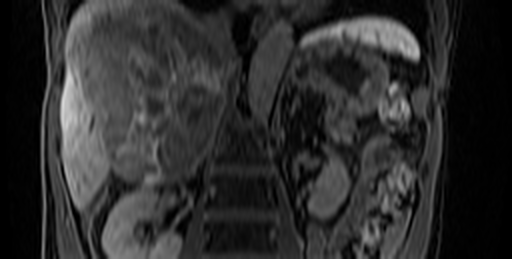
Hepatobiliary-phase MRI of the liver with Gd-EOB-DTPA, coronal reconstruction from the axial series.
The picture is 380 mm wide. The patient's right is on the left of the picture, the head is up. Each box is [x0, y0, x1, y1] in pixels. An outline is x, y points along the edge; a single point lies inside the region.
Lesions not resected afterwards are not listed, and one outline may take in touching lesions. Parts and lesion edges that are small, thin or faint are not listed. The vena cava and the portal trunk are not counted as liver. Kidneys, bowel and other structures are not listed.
Located structures:
- Liver: outline 84,0 179,0 201,17 203,31 209,33 217,49 227,53 225,95 229,99 223,102 225,116 207,156 197,159 199,168 196,173 189,173 186,181 135,185 113,169 91,195 87,209 80,209 66,180 60,94 66,83 70,21 and outline 355,16 388,16 390,20 404,24 407,31 419,41 419,59 409,60 407,56 397,56 395,52 381,48 379,44 361,44 354,35 351,39 334,39 329,35 327,39 319,39 316,44 300,43 303,32 311,32 313,28 325,28 327,24 335,24 337,20 353,20
- Spleen: outline 417,89 427,90 427,104 425,106 425,116 418,116 414,108 412,94
- Focal liver lesion: outline 107,8 194,12 201,35 229,57 215,140 176,181 135,185 112,168 104,148 100,122 108,110 96,108 82,83 78,41 92,31 94,13; 139 mm across on this slice; hypointense to the surrounding liver